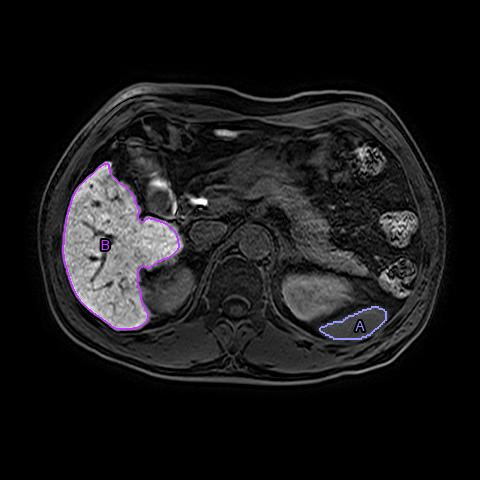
Gd-EOB-DTPA MRI, hepatobiliary phase, before liver resection, axial image, with lettered outlines.
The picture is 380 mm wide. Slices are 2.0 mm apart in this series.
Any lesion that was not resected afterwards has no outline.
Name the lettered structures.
A: spleen
B: liver